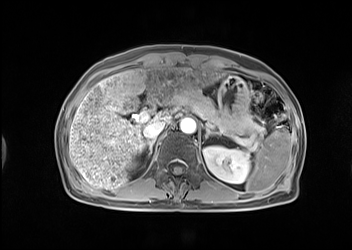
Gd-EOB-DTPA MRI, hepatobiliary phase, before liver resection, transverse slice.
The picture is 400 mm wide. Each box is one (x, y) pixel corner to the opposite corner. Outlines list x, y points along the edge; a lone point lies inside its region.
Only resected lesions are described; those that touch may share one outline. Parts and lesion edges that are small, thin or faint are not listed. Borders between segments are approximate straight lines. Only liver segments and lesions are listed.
{"Couinaud segment I": "(162, 116)", "Couinaud segment III": "(148, 68) to (221, 106)", "Couinaud segment IV": "outline 131,69 147,69 149,88 149,102 148,102 147,94 144,90 137,95 138,105 133,112 124,115 87,95 88,92 99,81", "Couinaud segment V": "outline 86,95 118,112 124,119 128,120 133,125 141,126 141,135 143,139 70,147 71,126 77,110", "Couinaud segment VI": "(70, 140) to (146, 188)", "hepatic lesion": "(106, 69) to (145, 98); located in Couinaud segment IV; longest diameter 49 mm here"}